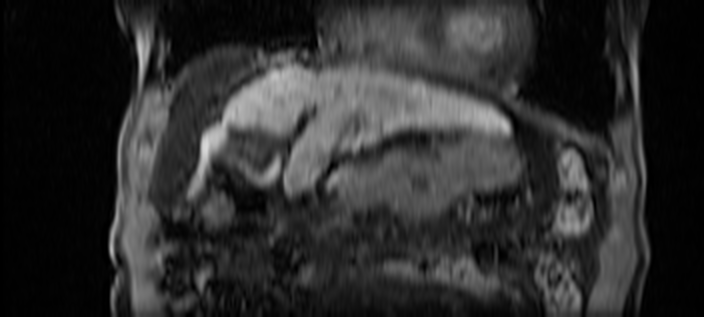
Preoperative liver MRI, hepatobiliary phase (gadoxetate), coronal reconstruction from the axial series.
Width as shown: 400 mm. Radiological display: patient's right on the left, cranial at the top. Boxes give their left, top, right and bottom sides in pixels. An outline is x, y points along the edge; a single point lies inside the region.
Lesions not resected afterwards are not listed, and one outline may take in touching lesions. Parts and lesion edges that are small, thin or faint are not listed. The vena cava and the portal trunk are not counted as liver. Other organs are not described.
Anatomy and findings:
- Liver: point (212, 139) and outline (285, 63) (298, 63) (301, 69) (368, 63) (371, 69) (432, 79) (484, 100) (507, 125) (490, 131) (486, 126) (395, 126) (360, 147) (333, 147) (317, 175) (315, 194) (286, 194) (284, 170) (318, 107) (301, 110) (292, 131) (233, 131) (224, 120) (235, 95)